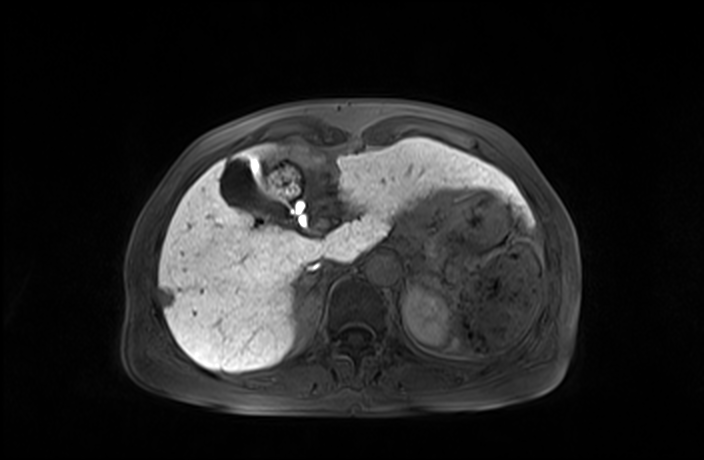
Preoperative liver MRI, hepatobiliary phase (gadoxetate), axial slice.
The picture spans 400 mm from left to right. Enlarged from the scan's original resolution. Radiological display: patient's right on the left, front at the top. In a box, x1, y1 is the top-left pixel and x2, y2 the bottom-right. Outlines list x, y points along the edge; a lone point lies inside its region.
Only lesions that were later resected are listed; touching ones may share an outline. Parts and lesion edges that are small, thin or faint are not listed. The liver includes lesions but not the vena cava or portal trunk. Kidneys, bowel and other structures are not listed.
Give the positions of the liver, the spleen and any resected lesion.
The liver occupies outline 406,138 431,138 505,172 535,227 487,187 428,191 382,217 387,235 351,263 316,253 299,268 291,280 293,339 279,363 226,373 182,349 158,301 162,248 182,200 208,170 225,158 219,195 234,210 317,240 364,215 338,193 338,158 and point (302, 157). The spleen occupies x1=458 y1=248 x2=539 y2=353. The lesion is seen at x1=158 y1=286 x2=175 y2=307, 13 mm across on this slice, hypointense to the surrounding liver.